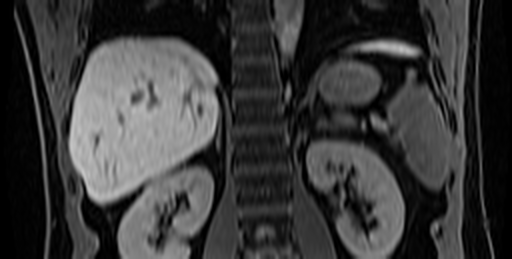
Liver MRI in the hepatobiliary phase after gadoxetic acid, coronal reformatted image.
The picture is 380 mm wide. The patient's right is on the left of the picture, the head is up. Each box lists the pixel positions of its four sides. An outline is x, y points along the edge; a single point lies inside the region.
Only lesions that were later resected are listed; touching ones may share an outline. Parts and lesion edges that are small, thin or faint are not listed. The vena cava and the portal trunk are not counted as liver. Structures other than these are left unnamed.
The liver lies at left=70, top=36, right=217, bottom=201 and left=348, top=40, right=417, bottom=56. The spleen is seen at left=386, top=69, right=449, bottom=189.
No resected lesion lies on this slice.